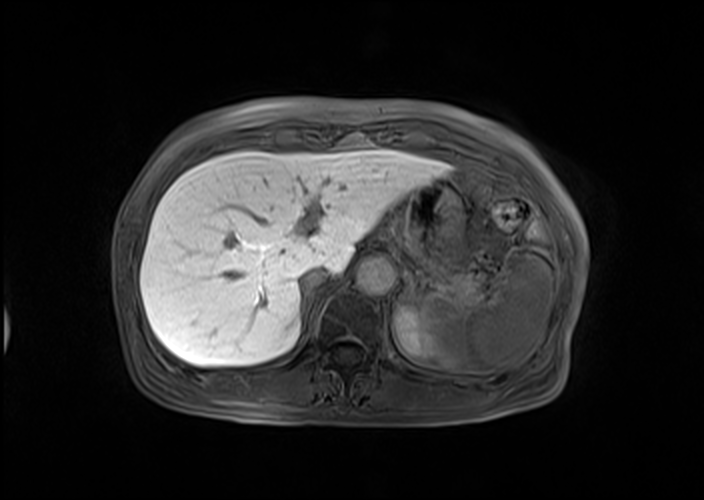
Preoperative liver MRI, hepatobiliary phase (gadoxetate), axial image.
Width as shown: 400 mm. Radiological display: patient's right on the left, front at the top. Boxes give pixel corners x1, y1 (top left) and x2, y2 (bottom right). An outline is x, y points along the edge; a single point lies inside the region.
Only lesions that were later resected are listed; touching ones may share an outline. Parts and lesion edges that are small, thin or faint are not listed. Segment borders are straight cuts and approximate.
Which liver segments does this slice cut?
Segments I, II, IV, VII and VIII.
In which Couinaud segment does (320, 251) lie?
Segment I.
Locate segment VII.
Outline 142,270 301,274 299,337 289,351 271,361 209,367 188,363 187,359 168,349 154,333 146,313.
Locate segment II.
Outline 336,152 411,154 445,164 447,173 398,195 354,245 339,237 316,233 320,221 322,156.
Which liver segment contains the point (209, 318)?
Segment VII.